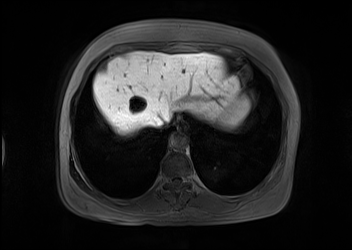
Gd-EOB-DTPA MRI, hepatobiliary phase, before liver resection, axial slice.
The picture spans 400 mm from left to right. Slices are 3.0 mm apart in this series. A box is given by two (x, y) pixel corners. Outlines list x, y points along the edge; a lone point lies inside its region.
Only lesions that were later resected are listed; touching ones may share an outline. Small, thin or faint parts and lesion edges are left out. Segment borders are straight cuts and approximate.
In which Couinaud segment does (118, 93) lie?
Segment VIII (right anterior section, superior).
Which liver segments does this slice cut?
Segments II, IV, VII and VIII.
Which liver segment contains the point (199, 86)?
Segment II (left lateral section, superior).
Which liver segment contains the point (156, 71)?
Segment IV (left medial section).